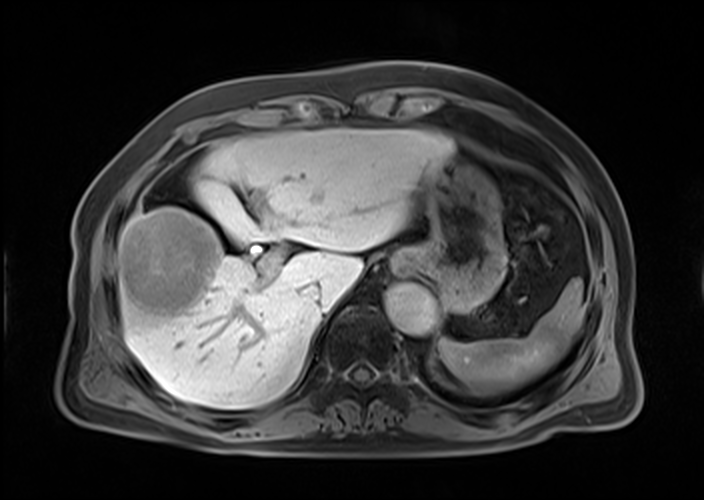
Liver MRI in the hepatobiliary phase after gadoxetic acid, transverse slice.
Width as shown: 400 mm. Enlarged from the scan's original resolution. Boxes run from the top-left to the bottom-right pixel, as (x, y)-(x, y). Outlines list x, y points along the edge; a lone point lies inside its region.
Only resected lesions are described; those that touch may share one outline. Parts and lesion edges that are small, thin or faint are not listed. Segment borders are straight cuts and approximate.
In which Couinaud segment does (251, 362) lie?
Couinaud segment VI.
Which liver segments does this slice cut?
Couinaud segments I, III, IV, V and VI.
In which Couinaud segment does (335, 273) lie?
Couinaud segment I.
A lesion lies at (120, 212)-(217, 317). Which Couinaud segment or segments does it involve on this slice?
Couinaud segment V.
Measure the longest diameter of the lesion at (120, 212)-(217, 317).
About 61 mm.
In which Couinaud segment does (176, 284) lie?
Couinaud segment V.
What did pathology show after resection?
Hepatocellular carcinoma.